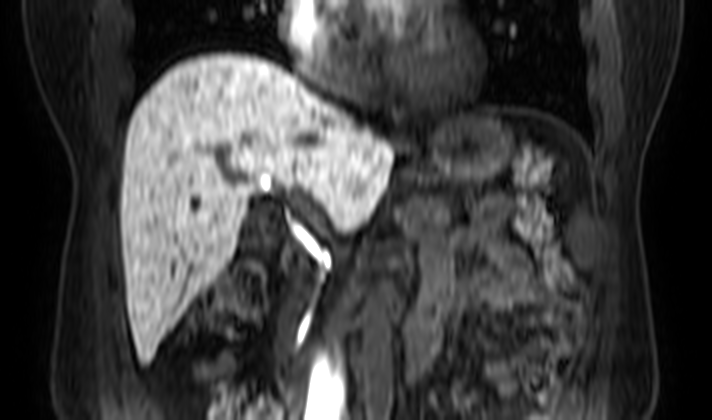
Gd-EOB-DTPA MRI, hepatobiliary phase, before liver resection, coronal reconstruction from the axial series.
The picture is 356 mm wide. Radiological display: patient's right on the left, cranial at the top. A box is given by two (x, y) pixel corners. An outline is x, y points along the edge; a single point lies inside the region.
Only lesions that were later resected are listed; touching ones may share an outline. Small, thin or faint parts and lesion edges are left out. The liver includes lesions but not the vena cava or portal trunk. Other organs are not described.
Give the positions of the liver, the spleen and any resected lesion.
The liver lies at outline (209, 52) (244, 52) (274, 64) (321, 104) (340, 112) (353, 128) (366, 128) (384, 140) (391, 149) (391, 166) (371, 214) (346, 231) (334, 226) (308, 185) (298, 179) (241, 179) (249, 190) (231, 258) (163, 333) (153, 362) (143, 363) (130, 322) (120, 226) (126, 137) (150, 89) (177, 64). The spleen occupies (566, 212)-(597, 267).
No lesion that was later resected is cut by this slice.